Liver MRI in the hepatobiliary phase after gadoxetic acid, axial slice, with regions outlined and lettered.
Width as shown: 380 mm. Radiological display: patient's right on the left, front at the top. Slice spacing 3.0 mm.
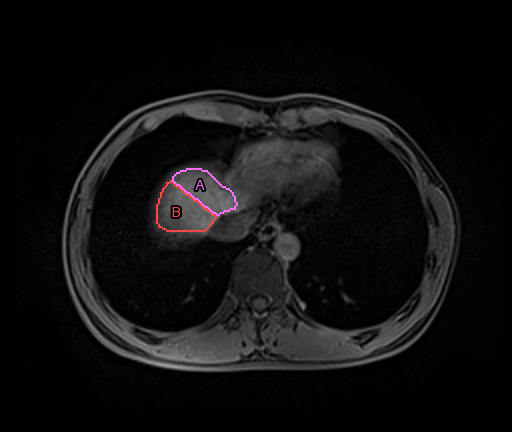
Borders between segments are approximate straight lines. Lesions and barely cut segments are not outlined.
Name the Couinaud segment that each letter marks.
A: S4
B: S8